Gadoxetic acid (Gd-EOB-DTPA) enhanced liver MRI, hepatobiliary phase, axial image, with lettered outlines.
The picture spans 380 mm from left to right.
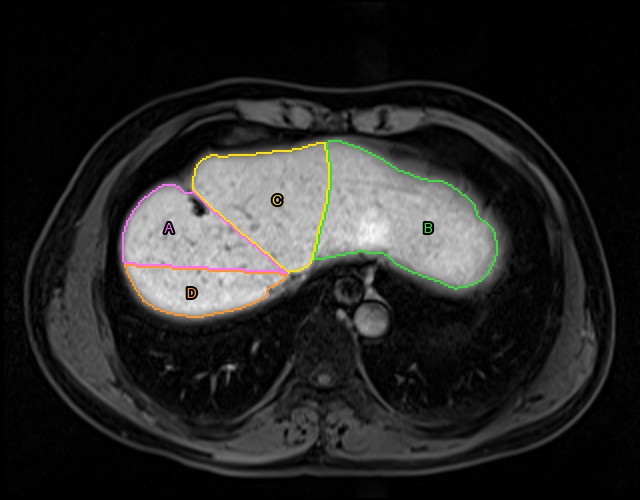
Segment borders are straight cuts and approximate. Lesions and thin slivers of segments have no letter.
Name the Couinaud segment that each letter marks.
A: segment VIII
B: segment II
C: segment IV
D: segment VII